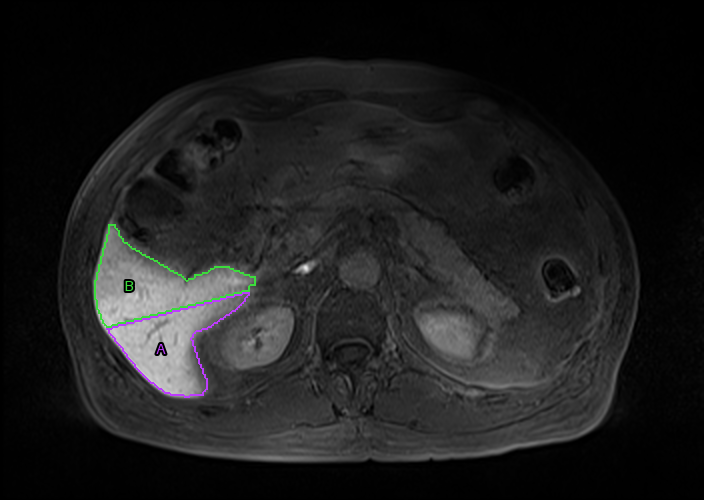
Gd-EOB-DTPA MRI, hepatobiliary phase, before liver resection, axial slice, with lettered outlines.
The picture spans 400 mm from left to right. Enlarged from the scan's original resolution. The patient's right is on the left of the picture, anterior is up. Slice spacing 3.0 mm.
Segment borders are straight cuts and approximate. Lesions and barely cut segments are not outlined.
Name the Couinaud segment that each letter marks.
A: Couinaud segment VI
B: Couinaud segment V